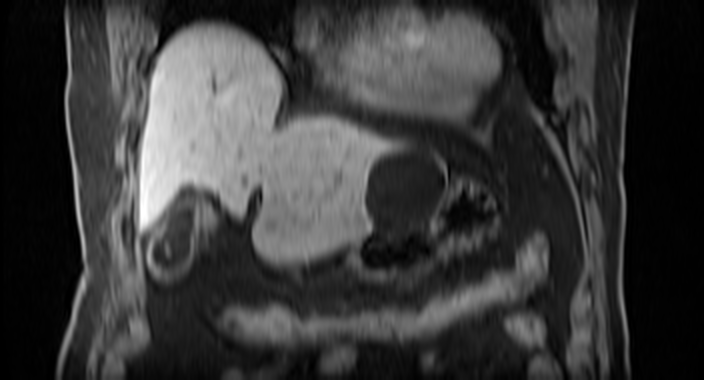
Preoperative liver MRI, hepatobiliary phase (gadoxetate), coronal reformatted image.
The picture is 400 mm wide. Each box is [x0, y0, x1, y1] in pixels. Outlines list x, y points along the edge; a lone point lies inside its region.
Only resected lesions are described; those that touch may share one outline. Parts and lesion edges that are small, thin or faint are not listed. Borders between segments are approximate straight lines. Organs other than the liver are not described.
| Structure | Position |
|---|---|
| S2 | outline 299,116 336,116 371,137 388,137 391,143 405,143 407,148 428,148 447,164 445,188 270,189 278,183 284,159 312,146 311,142 294,141 290,128 |
| S3 | outline 267,190 441,190 441,193 435,215 429,217 420,231 411,231 409,236 359,236 348,247 335,247 318,263 305,263 302,268 277,268 274,263 261,263 254,257 250,236 260,201 |
| S4 | outline 189,26 230,26 256,42 275,64 283,91 273,135 292,132 295,143 311,143 283,159 277,183 264,195 249,196 242,221 218,204 214,189 140,163 148,116 168,98 168,48 |
| S5 | outline 140,185 183,185 175,199 169,201 163,215 151,223 143,236 138,236 |
| S8 | outline 140,164 151,164 151,167 153,169 160,169 163,174 174,174 176,179 186,179 187,183 186,184 140,184 140,175 138,172 and outline 162,48 167,48 165,54 165,93 167,98 164,105 160,105 159,109 155,110 152,115 148,115 152,80 156,72 156,59 160,56 |
| liver lesion | outline 401,148 428,148 434,153 437,167 445,175 445,188 437,201 435,215 429,217 420,231 407,231 405,236 372,236 372,223 364,204 366,175 375,158 382,158 385,153 398,153; in S2 and S3; 59 mm across on this slice; darker than the surrounding parenchyma |